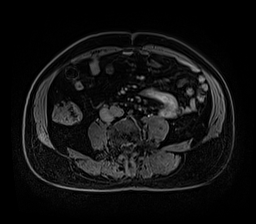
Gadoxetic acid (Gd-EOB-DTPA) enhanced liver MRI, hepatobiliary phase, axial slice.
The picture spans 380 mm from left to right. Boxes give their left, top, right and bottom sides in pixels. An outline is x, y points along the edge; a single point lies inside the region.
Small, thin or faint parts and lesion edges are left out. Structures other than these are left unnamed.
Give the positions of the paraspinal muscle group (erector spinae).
Right paraspinal muscle group (erector spinae): left=77, top=158, right=123, bottom=178. The left paraspinal muscle group (erector spinae) is seen at left=139, top=150, right=179, bottom=177.